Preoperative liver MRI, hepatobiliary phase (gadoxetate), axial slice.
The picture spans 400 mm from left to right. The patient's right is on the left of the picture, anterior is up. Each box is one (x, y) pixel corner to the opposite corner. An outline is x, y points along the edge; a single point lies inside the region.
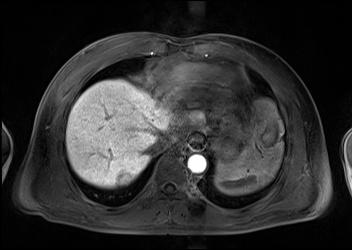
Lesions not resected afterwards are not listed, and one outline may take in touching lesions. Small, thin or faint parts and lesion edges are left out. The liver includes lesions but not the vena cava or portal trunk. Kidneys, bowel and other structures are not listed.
Anatomy and findings:
- Liver: (66, 80) to (172, 188)
- Liver lesion: (115, 170) to (133, 186); longest diameter 23 mm here; hypointense to the surrounding liver